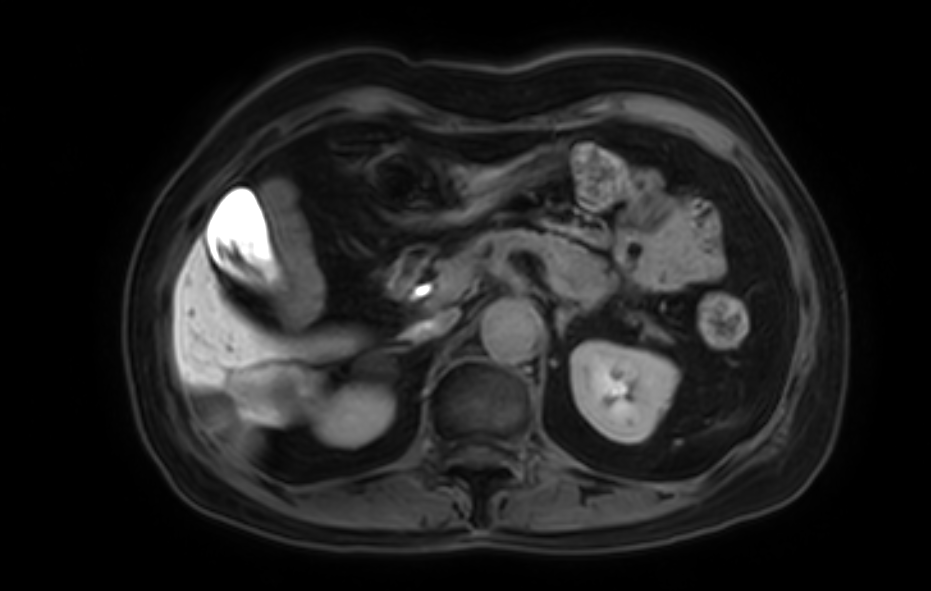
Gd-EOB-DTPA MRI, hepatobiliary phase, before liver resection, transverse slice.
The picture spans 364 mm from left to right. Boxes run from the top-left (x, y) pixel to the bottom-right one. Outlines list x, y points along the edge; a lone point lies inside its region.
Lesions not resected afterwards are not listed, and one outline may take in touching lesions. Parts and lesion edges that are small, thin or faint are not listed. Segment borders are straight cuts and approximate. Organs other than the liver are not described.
Segment V occupies outline 202,234 220,291 238,313 265,334 301,335 332,326 361,326 373,334 373,339 365,345 185,387 173,355 175,282 191,243. Segment VI is seen at outline 362,346 337,361 304,364 327,384 316,418 299,424 257,421 253,433 241,441 226,438 199,415 185,388. The hepatic lesion is seen at outline 281,364 308,365 321,381 318,394 292,418 279,423 248,420 225,400 238,371, in segment VI, 38 mm across on this slice.